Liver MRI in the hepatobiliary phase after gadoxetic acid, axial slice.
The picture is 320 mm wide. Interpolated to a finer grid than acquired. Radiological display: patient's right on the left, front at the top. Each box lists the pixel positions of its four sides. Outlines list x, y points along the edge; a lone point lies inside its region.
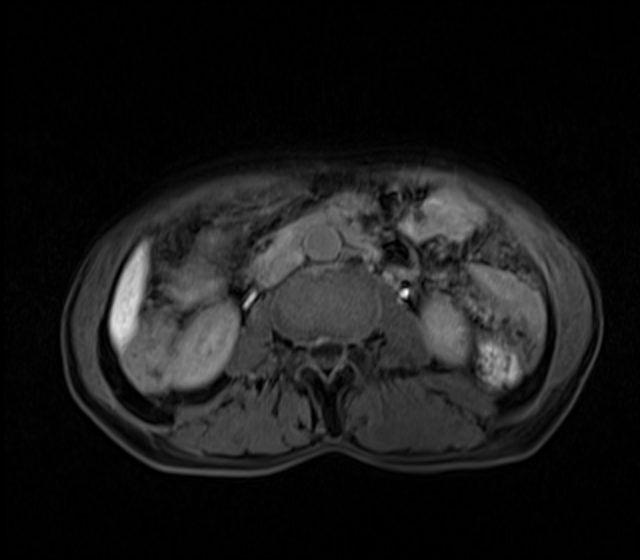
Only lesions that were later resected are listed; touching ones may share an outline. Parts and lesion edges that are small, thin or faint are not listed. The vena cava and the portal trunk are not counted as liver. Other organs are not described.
The liver is seen at outline (142, 242) (147, 244) (149, 255) (141, 280) (141, 289) (137, 294) (135, 329) (127, 345) (123, 349) (118, 349) (112, 343) (110, 335) (112, 304) (118, 295) (120, 276) (134, 248). The right paraspinal musculature lies at left=178, top=382, right=309, bottom=453. The left paraspinal musculature is seen at left=346, top=384, right=479, bottom=449.